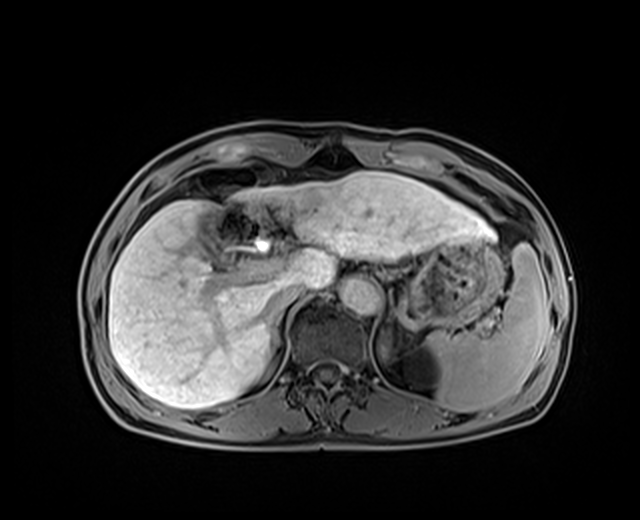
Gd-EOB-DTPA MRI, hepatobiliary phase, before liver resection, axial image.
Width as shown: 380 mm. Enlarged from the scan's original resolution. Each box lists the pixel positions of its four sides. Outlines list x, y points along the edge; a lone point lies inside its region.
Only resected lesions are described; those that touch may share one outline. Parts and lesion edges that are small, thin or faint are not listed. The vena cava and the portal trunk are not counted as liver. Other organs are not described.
{"liver": "outline (350, 170) (393, 172) (445, 192) (487, 220) (497, 243) (454, 237) (393, 261) (336, 257) (329, 285) (270, 291) (261, 315) (271, 357) (235, 401) (176, 409) (130, 381) (110, 349) (108, 288) (154, 214) (180, 200) (217, 202) (195, 222) (187, 253) (220, 284) (269, 284) (304, 247) (294, 214) (275, 199) (228, 196)", "spleen": "outline (520, 244) (525, 244) (533, 254) (537, 273) (543, 282) (545, 325) (535, 355) (525, 373) (507, 393) (483, 407) (456, 409) (446, 403) (456, 373) (456, 348) (466, 336) (489, 338) (500, 331) (512, 280) (516, 279) (514, 252)"}
This slice passes through no resected lesion.